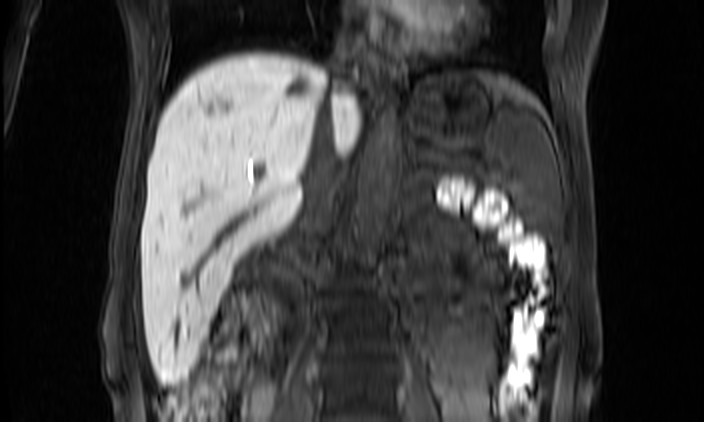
Liver MRI in the hepatobiliary phase after gadoxetic acid, coronal reconstruction from the axial series.
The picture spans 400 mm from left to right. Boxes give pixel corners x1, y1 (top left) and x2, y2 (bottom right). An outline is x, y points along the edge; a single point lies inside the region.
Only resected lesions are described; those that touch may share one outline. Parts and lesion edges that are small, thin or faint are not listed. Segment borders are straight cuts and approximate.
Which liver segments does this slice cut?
Segments 1, 6 and 7.
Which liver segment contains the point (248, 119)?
Segment 7.
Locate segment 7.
Outline 229,53 292,53 313,69 325,69 325,83 315,101 311,151 299,184 148,184 160,122 174,91 196,69 204,69 207,63.
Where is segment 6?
Outline 148,185 299,185 301,191 289,225 249,247 245,257 237,259 207,336 197,344 197,357 187,370 186,384 160,383 146,341 142,222.